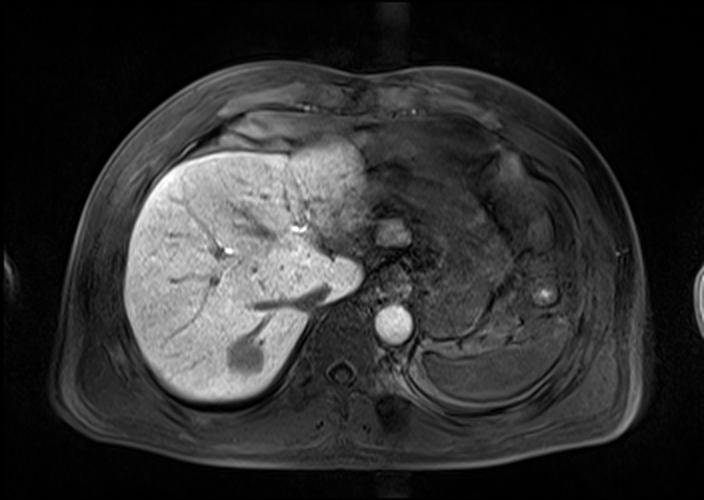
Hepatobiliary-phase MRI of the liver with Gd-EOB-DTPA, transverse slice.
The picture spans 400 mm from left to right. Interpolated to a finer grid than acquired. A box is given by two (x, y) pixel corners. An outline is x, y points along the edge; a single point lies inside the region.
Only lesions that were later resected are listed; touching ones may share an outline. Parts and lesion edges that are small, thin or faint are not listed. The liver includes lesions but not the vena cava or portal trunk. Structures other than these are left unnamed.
The liver is seen at outline (334, 144) (353, 148) (363, 187) (355, 219) (345, 227) (320, 229) (315, 247) (324, 256) (355, 262) (361, 281) (327, 303) (323, 285) (291, 302) (305, 314) (305, 325) (259, 391) (233, 399) (182, 395) (142, 353) (124, 299) (130, 240) (148, 196) (176, 166) (210, 154) (291, 158). The spleen is seen at outline (544, 334) (561, 338) (553, 361) (511, 393) (454, 393) (430, 373) (430, 356) (455, 358) (456, 362) (485, 358) (498, 350) (519, 348). The focal liver lesion is seen at outline (250, 334) (263, 340) (263, 367) (255, 373) (242, 375) (228, 369) (226, 350) (234, 338), longest diameter 26 mm here, hypointense to the surrounding liver.